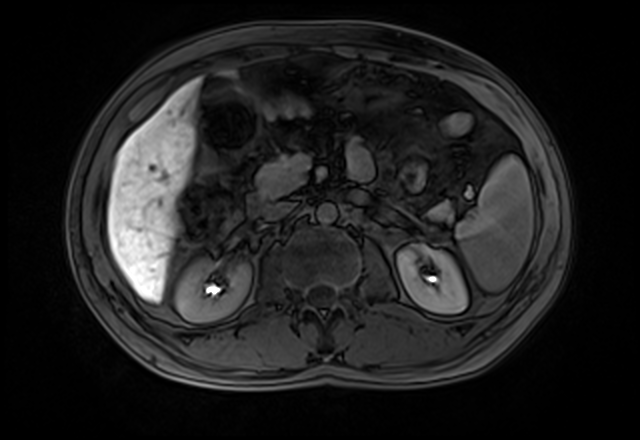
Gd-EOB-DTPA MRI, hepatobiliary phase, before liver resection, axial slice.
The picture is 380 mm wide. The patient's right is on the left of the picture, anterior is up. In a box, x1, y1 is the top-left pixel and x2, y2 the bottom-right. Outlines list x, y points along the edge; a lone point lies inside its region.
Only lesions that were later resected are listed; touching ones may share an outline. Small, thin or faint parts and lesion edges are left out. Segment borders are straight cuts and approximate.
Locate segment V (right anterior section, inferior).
Outline 190,82 195,84 189,108 193,151 183,185 114,179 118,154 126,140 174,92.
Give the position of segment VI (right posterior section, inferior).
Outline 114,180 161,182 179,188 173,202 175,229 165,256 163,289 157,301 142,297 134,289 112,251 108,208.
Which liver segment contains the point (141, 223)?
Segment VI (right posterior section, inferior).
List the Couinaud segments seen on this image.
Segments V and VI.